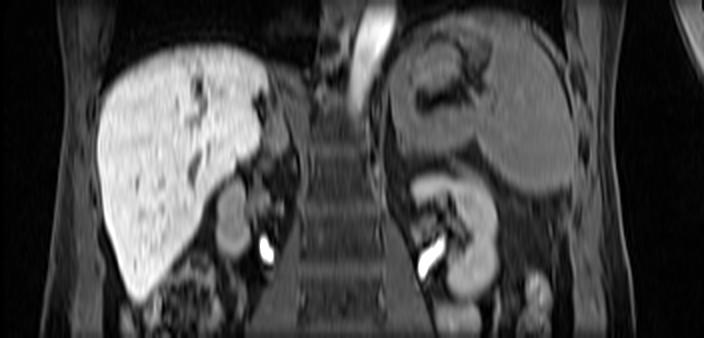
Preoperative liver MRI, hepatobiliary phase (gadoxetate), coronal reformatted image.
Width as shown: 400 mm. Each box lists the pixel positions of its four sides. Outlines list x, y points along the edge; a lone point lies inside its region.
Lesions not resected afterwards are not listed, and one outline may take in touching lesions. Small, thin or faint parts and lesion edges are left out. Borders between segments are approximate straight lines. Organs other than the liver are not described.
Couinaud segment VI: (156, 172). Couinaud segment VII lies at (194, 81).